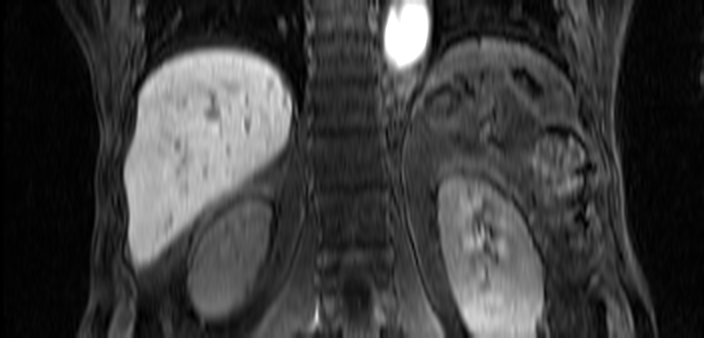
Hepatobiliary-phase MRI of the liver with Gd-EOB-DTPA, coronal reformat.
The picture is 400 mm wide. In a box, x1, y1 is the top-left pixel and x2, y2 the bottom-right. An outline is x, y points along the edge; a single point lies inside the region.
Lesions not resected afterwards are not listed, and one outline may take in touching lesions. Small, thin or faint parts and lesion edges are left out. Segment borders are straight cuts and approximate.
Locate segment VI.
Outline 135,132 289,132 289,135 272,163 251,173 238,189 231,189 212,205 205,205 150,263 135,263 128,241 130,207 124,183 124,165.
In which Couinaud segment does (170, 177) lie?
Segment VI.
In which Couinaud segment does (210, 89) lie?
Segment VII.
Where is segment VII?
Outline 192,48 245,48 247,53 268,58 271,67 281,75 283,88 291,91 291,130 136,131 136,112 144,80 162,67 165,58 190,53.
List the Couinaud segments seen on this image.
Segments VI and VII.